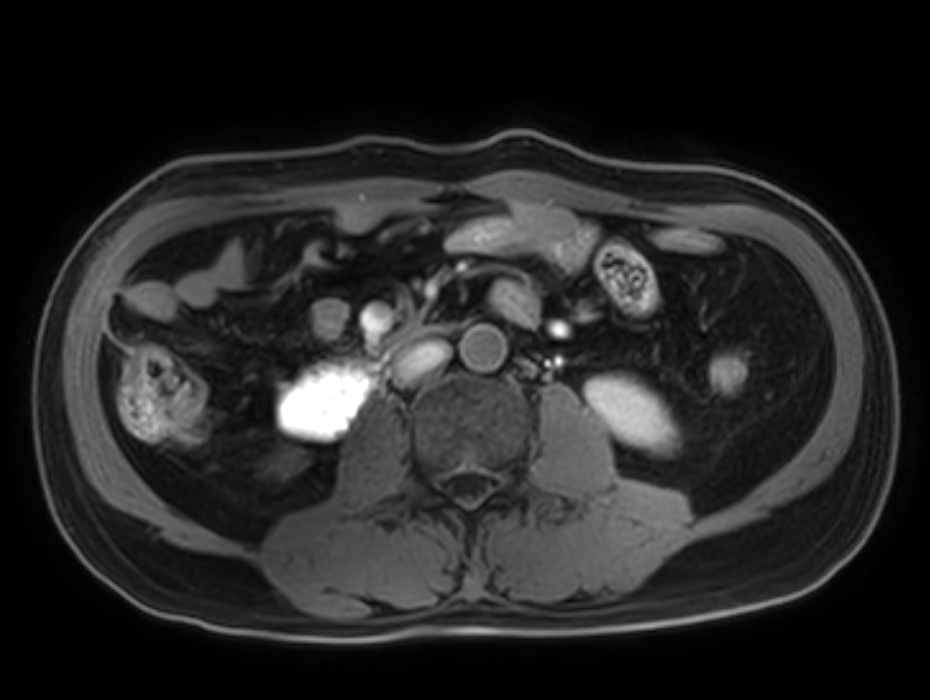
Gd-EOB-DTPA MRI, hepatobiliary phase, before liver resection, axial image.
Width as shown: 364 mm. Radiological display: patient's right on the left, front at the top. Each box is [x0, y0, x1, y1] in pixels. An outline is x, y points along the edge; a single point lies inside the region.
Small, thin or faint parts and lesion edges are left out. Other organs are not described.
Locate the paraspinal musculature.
The right paraspinal musculature occupies outline 326,506 362,513 386,534 413,520 441,522 459,548 451,590 423,609 400,609 366,599 372,611 353,619 316,615 295,606 262,568 265,539 288,514. The left paraspinal musculature is seen at outline 594,501 677,529 676,547 647,581 619,597 603,588 575,592 547,605 518,603 501,590 488,557 488,541 513,508 518,504 523,511 532,508 554,528 569,524.